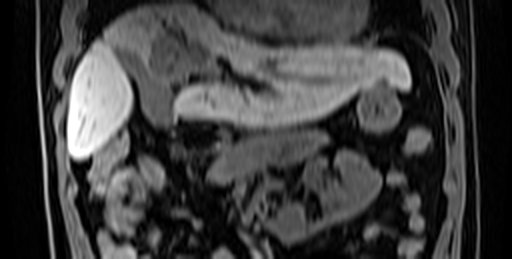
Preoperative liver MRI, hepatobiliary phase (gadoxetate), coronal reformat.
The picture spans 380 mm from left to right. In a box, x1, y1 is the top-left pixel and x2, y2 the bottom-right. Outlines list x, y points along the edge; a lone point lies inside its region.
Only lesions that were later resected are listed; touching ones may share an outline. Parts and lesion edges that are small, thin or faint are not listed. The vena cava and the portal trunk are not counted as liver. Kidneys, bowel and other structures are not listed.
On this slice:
- Liver: outline 139,4 188,4 214,16 220,32 236,32 259,49 393,49 405,57 413,87 361,84 315,124 180,120 172,98 183,85 250,82 211,64 188,80 153,80 139,52 118,48 131,104 90,157 71,157 68,86 78,61 115,16
- Lesion: outline 159,32 186,32 199,49 209,49 209,55 200,64 196,64 195,71 189,72 184,80 165,80 162,76 155,76 148,71 148,57 152,41; longest diameter 48 mm here